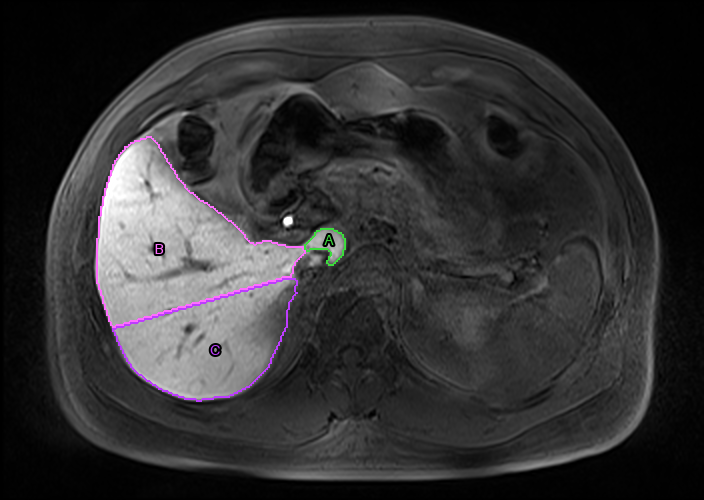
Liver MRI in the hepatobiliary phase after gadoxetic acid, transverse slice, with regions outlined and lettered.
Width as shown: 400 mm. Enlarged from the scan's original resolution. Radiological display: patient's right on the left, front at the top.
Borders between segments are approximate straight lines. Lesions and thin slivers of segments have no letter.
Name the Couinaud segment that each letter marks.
A: segment I
B: segment V
C: segment VI